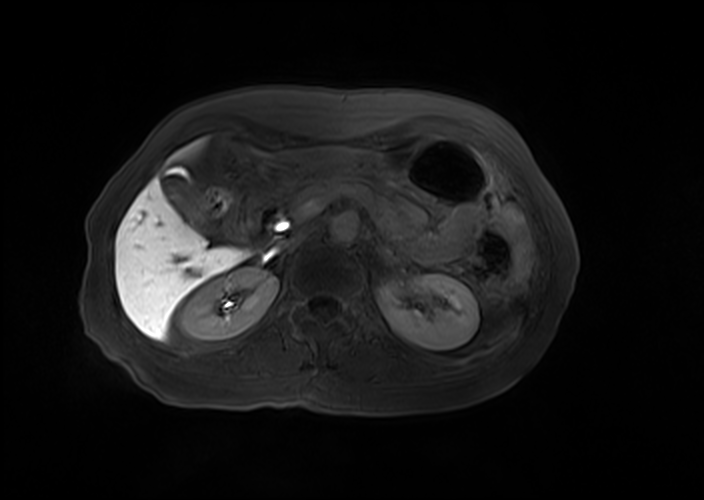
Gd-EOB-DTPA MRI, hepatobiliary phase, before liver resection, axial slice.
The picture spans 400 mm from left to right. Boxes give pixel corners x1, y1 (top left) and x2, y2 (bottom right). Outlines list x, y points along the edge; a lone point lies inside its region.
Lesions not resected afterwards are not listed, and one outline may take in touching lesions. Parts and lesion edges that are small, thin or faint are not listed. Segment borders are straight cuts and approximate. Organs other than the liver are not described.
Segment 5 occupies outline 154,176 167,205 182,224 207,242 208,248 227,248 249,252 249,255 229,269 200,281 181,297 126,313 116,287 116,234 128,210. Segment 6 is seen at outline 182,296 173,306 167,318 167,339 165,341 152,339 137,325 134,325 128,317 128,312 132,310 139,310 146,306 153,306.
This slice passes through no resected lesion.